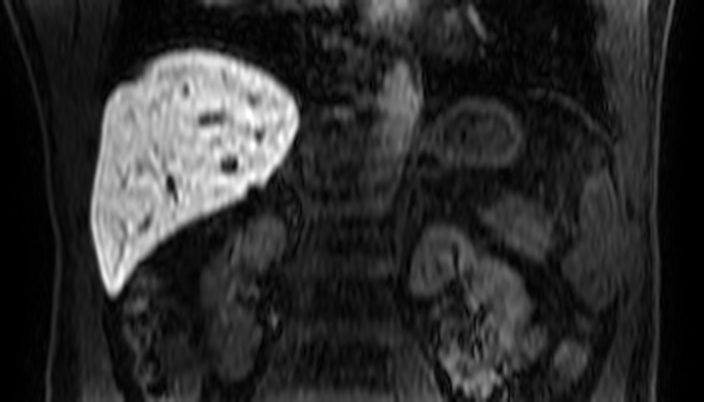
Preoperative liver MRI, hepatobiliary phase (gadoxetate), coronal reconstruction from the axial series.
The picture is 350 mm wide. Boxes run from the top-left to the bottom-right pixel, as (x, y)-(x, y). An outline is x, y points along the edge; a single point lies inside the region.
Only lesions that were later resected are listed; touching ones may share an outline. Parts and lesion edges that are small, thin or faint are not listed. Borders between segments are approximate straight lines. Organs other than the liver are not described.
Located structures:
- Segment 5: outline (103, 136) (147, 137) (149, 248) (143, 256) (115, 256) (113, 260) (100, 260) (98, 256) (92, 202)
- Segment 6: outline (115, 257) (136, 257) (137, 260) (125, 274) (117, 292) (108, 292) (100, 261) (113, 261) and outline (104, 133) (293, 135) (265, 183) (245, 192) (242, 204) (225, 204) (208, 216) (181, 220) (150, 248) (148, 137)
- Segment 7: outline (191, 48) (220, 52) (264, 72) (291, 97) (297, 113) (295, 131) (104, 132) (108, 101) (119, 88) (143, 76) (163, 56) (189, 52)